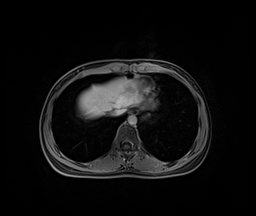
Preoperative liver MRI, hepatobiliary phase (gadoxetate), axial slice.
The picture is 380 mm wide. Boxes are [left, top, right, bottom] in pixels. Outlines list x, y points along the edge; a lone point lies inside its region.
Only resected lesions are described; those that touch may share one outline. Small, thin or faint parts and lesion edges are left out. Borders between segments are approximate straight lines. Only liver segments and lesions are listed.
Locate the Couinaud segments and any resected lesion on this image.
S1 is seen at outline 120,108 123,108 124,109 125,109 125,110 120,114 116,114 115,110 116,109 119,109. S2 lies at outline 121,79 132,81 137,80 142,85 142,90 140,92 142,99 140,102 137,104 130,104 124,108 120,107. S4 lies at outline 117,79 120,79 120,82 119,83 119,108 112,108 111,109 96,86 108,83. S7: outline 90,114 102,114 101,114 100,115 98,115 97,116 95,116 94,117 87,117 86,116 85,116 85,115 89,115. S8: outline 92,86 95,86 97,88 98,91 110,108 109,110 107,110 103,113 81,113 78,107 79,97 83,92 89,89. Hepatic lesion: outline 133,80 137,80 142,85 142,90 140,92 128,93 124,88 124,85 126,83, located in S2, 29 mm across on this slice.